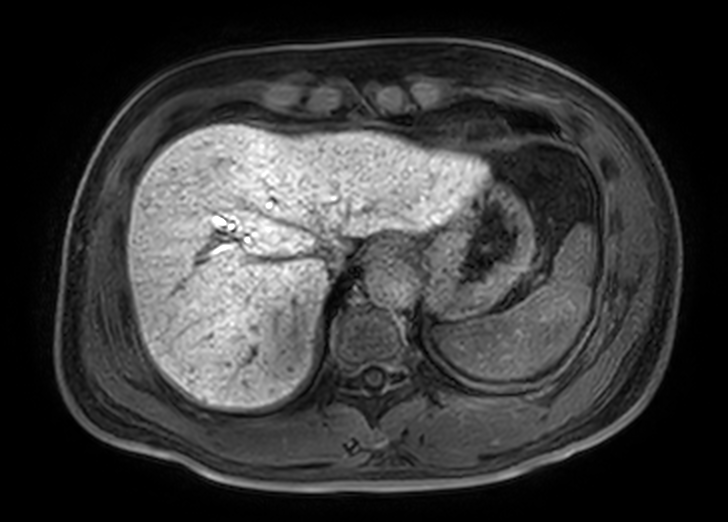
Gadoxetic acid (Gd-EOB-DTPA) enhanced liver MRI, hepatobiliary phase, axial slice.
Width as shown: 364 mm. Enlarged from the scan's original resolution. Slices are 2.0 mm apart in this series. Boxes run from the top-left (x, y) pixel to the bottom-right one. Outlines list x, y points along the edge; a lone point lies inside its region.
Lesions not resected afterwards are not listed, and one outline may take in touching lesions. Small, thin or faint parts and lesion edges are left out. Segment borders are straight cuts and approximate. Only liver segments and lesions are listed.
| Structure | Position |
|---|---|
| segment II | (290, 132) to (485, 237) |
| segment IV | outline 222,124 247,126 289,138 317,237 166,151 198,130 |
| segment VII | (132, 252) to (327, 407) |
| segment VIII | outline 164,152 315,236 311,249 305,253 130,277 128,234 134,196 150,166 |
No resected lesion lies on this slice.